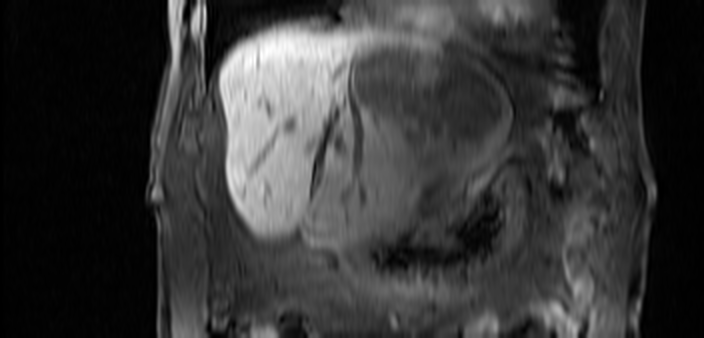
Hepatobiliary-phase MRI of the liver with Gd-EOB-DTPA, coronal reformatted image.
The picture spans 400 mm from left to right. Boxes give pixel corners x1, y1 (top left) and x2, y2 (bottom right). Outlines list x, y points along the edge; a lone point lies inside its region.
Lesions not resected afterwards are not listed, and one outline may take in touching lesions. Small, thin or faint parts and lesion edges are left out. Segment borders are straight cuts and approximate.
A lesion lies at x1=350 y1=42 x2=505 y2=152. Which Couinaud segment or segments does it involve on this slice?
Segment II with extension into segment III.
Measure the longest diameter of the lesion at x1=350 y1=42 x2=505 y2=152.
About 88 mm.
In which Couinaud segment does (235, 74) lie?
Segment VIII.
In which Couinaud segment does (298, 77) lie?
Segment IV.
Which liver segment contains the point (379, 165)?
Segment III.
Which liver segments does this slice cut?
Segments II, III, IV, V and VIII.
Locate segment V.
Outline 230,127 247,127 245,135 249,157 245,172 249,175 249,178 247,180 247,194 240,205 232,204 232,191 228,178.
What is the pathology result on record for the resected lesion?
Hepatocellular carcinoma.